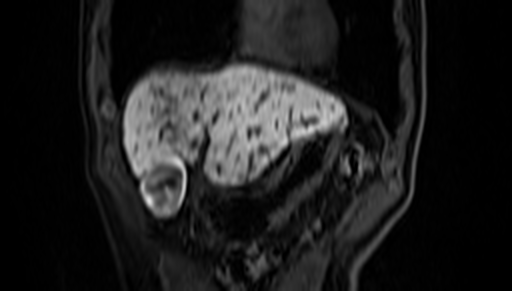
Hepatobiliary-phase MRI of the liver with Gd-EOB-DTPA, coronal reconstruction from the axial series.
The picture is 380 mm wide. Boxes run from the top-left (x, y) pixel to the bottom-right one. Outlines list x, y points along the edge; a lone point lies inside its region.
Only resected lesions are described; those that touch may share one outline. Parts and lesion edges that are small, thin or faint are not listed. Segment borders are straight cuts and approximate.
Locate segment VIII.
Outline 135,89 135,95 141,114 139,128 124,128 124,114 126,111 126,106 130,99 130,94.
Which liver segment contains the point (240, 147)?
Segment III.
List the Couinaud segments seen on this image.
Segments II, III, IV, V and VIII.